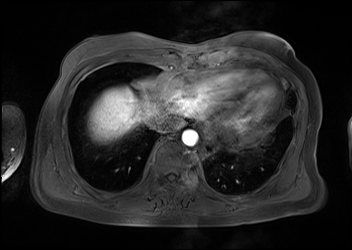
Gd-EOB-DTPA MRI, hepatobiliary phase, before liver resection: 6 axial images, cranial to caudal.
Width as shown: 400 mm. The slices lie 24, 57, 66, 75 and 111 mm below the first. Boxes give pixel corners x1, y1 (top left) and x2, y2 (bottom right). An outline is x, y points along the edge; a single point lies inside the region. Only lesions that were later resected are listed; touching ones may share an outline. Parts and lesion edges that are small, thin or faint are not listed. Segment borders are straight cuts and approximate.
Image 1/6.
Seen here: Couinaud segments VII and VIII.
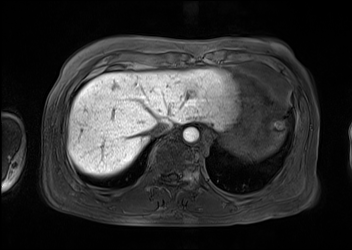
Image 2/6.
Seen here: Couinaud segments II, IV, VII and VIII.
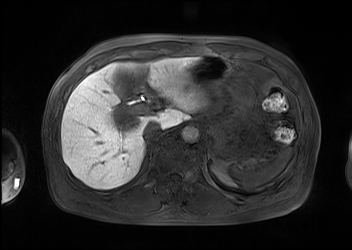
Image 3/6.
Seen here: Couinaud segments I, III, IV, V and VI. Hepatic lesion at x1=112 y1=106 x2=140 y2=131, lying in Couinaud segment V, 36 mm across on this slice, hypointense to the surrounding liver.
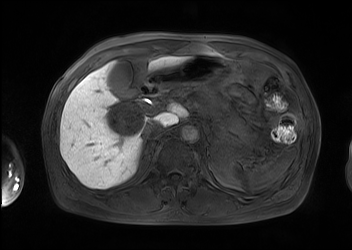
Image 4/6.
Seen here: Couinaud segments I, III, V and VI. Hepatic lesion at x1=107 y1=104 x2=143 y2=135, in Couinaud segment V, longest diameter 43 mm here, darker than the surrounding parenchyma.
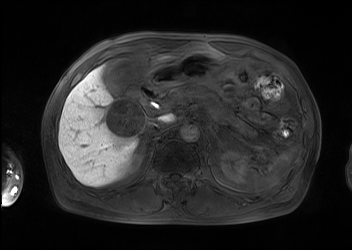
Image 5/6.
Seen here: Couinaud segments I, V and VI. Hepatic lesion at x1=106 y1=100 x2=144 y2=137, lying in Couinaud segment V, longest diameter 46 mm here, hypointense to the surrounding liver.
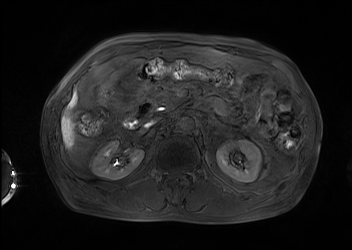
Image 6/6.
Seen here: the liver.
Impression: hepatic lesion in Couinaud segment V, up to 46 mm across; later resected. Histology of the resected specimen: hepatocellular carcinoma.